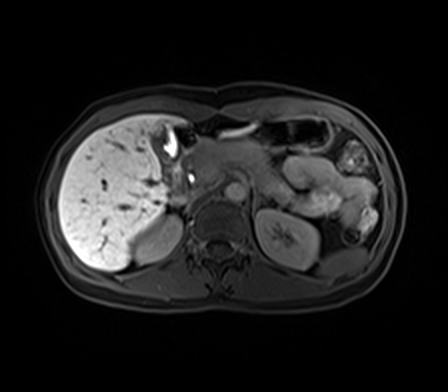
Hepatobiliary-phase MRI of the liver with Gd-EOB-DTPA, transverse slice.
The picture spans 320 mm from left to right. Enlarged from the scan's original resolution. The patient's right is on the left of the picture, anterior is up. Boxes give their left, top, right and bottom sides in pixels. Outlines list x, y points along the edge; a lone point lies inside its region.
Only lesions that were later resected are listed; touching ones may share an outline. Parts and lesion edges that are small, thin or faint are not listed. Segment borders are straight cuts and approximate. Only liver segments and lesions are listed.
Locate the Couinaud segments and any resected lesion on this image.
Couinaud segment III: box left=220, top=122, right=257, bottom=137. Couinaud segment V occupies outline (132, 116) (147, 116) (147, 119) (151, 120) (149, 145) (159, 162) (157, 183) (163, 186) (163, 195) (140, 195) (103, 183) (64, 179) (74, 152) (90, 134). Couinaud segment VI is seen at outline (62, 180) (103, 184) (140, 196) (165, 198) (161, 213) (133, 238) (129, 259) (123, 267) (100, 269) (88, 265) (70, 247) (62, 231) (58, 211).